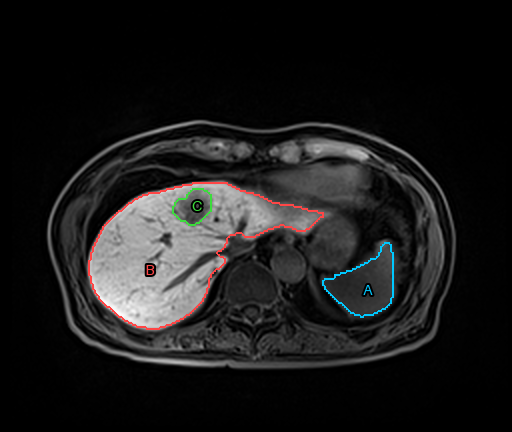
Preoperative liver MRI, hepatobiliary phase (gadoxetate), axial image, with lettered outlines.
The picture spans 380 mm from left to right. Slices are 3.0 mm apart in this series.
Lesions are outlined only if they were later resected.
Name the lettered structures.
A: spleen
B: liver
C: liver lesion (later resected)